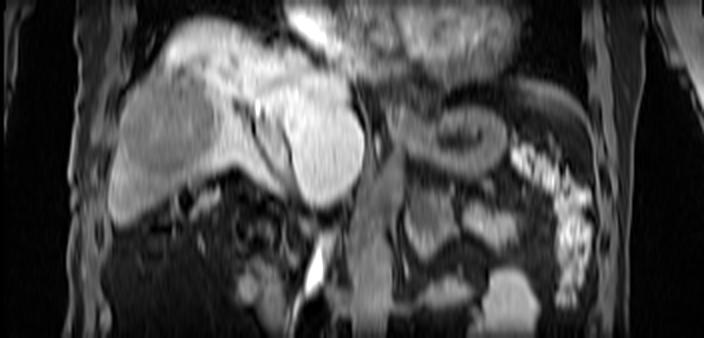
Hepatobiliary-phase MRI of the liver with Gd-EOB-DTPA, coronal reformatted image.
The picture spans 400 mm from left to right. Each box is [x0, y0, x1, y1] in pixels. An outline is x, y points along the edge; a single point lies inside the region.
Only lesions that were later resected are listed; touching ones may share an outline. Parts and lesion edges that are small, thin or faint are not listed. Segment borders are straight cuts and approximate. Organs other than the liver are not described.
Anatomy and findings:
- Segment I (caudate lobe): outline 333,100 342,100 357,117 363,133 363,162 347,194 341,194 338,200 331,200 328,205 317,205 308,194 302,194 294,178 286,127 295,116 308,116 320,106 330,106
- Segment II (left lateral section, superior): outline 327,79 346,79 349,98 345,104 342,99 333,99 330,105 320,105 318,110 320,101 324,98 322,91
- Segment IV (left medial section): outline 303,63 311,79 325,80 321,91 323,98 319,101 317,110 311,110 308,115 304,101 290,89 258,88 258,85 265,84 267,79 292,79 295,74 302,74
- Segment V (right anterior section, inferior): outline 118,132 248,132 277,188 253,184 240,168 221,168 188,179 180,189 167,189 134,221 117,226 110,215 108,175
- Segment VIII (right anterior section, superior): outline 197,16 232,21 267,48 304,58 302,73 267,78 257,88 290,90 305,115 282,131 274,120 245,120 245,131 117,131 128,96 150,77 176,27
- Liver lesion: outline 150,85 201,85 213,101 219,141 178,179 139,179 118,162 116,149 122,133 116,128 122,125 122,112 135,90 148,90; located in segments V and VIII; measuring 65 mm on this slice; darker than the surrounding parenchyma